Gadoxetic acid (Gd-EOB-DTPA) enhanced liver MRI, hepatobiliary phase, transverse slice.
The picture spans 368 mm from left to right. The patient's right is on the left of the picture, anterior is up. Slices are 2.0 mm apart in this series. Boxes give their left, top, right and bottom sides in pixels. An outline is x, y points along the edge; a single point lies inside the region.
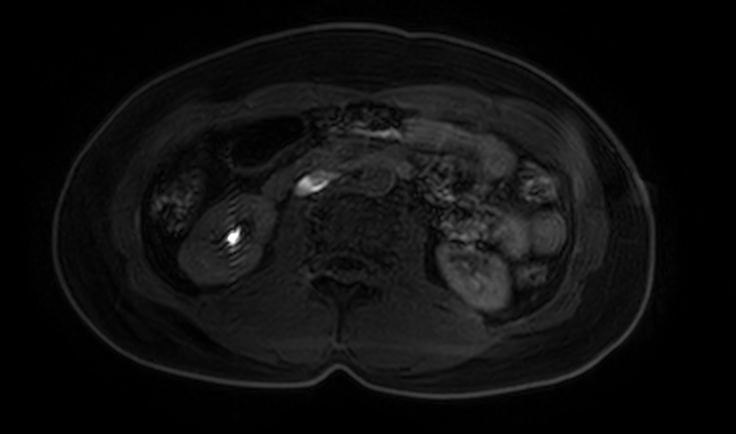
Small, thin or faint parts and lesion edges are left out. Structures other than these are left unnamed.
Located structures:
- Right back muscle group (paraspinal): left=202, top=282, right=333, bottom=361
- Left back muscle group (paraspinal): left=346, top=294, right=485, bottom=369